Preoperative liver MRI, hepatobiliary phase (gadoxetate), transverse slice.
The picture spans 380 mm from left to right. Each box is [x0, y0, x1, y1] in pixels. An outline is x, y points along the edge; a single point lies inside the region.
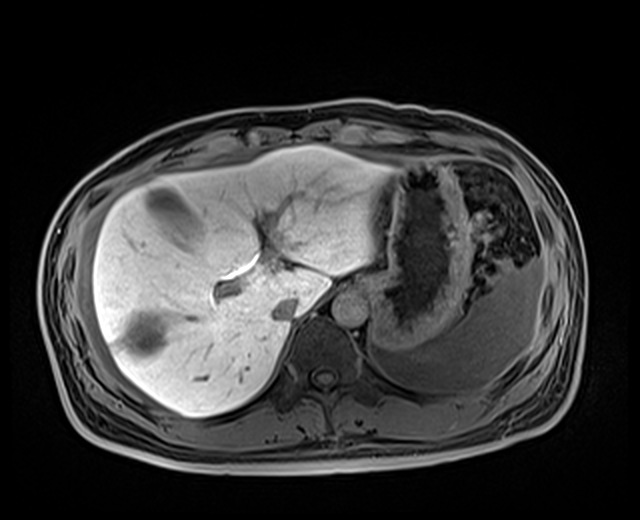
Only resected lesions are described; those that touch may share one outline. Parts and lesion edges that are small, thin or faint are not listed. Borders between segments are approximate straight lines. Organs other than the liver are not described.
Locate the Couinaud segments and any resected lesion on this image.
Segment I: outline 296,266 317,270 329,276 331,280 329,287 317,301 299,315 296,315 296,302 293,299 278,301 268,289 268,274. Segment III occupies outline 300,146 325,146 387,168 369,204 369,259 345,273 326,275 300,265 284,251 284,240 278,231 278,214 270,209 268,186 258,160 266,154. Segment IV is seen at outline 256,160 265,178 269,211 253,218 259,242 255,265 269,272 267,285 252,279 247,271 234,269 198,243 190,208 173,189 160,185 174,174 243,166. Segment VII occupies outline 262,316 271,316 287,324 285,339 269,377 239,405 209,415 186,415 142,389 122,371 102,331 102,328 112,326 245,320. Segment VIII: outline 124,196 143,206 174,242 195,240 233,268 215,284 220,298 239,294 246,278 267,286 277,300 271,315 102,327 94,299 94,262 104,222. The lesion occupies outline 152,306 179,310 183,314 183,319 165,336 169,345 149,365 138,365 125,357 118,357 110,349 110,340 118,333 122,322 134,310 147,310, in segment VII, partly also segment VIII, longest diameter 48 mm here, darker than the surrounding parenchyma.